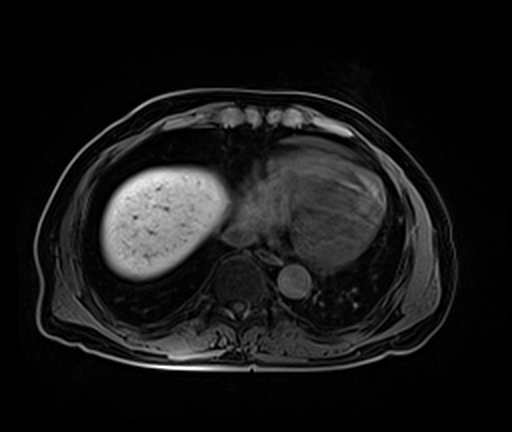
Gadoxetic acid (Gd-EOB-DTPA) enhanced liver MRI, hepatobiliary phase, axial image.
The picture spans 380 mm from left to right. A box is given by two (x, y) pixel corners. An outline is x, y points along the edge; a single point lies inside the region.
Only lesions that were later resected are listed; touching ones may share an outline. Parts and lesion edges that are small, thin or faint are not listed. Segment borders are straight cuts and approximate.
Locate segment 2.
Outline (208, 174) (211, 174) (215, 178) (215, 181) (221, 186) (223, 195) (225, 196) (225, 207) (219, 216) (219, 221) (218, 212) (216, 211) (216, 204) (214, 203) (214, 194) (212, 193) (212, 186) (210, 185) (210, 176).
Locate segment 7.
Outline (104, 248) (191, 249) (177, 263) (161, 273) (149, 277) (130, 277) (116, 271) (110, 265).
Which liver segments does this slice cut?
Segments 2, 4, 7 and 8.
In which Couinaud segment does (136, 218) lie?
Segment 8.
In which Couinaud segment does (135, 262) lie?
Segment 7.